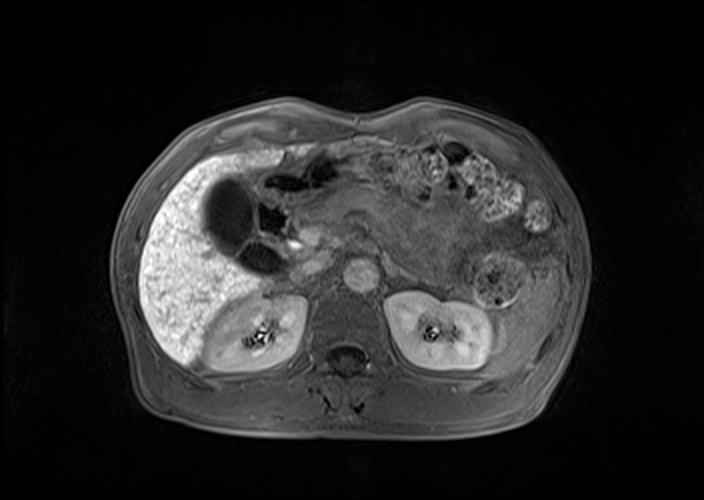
Hepatobiliary-phase MRI of the liver with Gd-EOB-DTPA, axial slice.
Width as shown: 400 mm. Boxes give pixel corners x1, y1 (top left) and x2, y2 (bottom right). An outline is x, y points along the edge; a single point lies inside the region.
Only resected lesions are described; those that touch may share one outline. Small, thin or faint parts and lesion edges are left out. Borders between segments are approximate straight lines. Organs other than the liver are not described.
Segment 4 lies at (207, 173). Segment 5 lies at (178, 262). Segment 6: (178, 327).
This slice passes through no resected lesion.